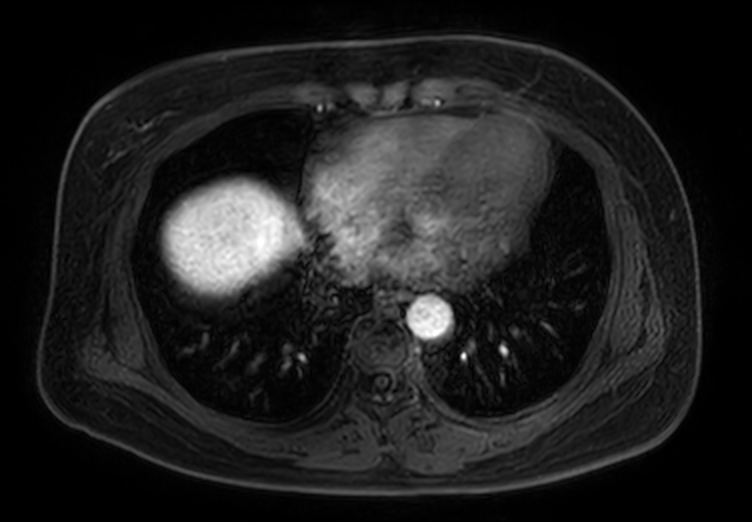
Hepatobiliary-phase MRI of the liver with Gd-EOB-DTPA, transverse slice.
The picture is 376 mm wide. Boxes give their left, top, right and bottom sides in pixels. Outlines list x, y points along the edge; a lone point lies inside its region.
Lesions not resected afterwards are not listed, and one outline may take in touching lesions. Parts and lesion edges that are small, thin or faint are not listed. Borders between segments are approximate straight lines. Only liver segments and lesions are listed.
Couinaud segment IV is seen at outline (246, 182) (255, 184) (271, 192) (287, 210) (291, 225) (288, 225) (273, 209) (270, 209) (250, 189) (250, 186). Couinaud segment VII occupies outline (200, 278) (249, 278) (249, 279) (245, 283) (242, 283) (239, 287) (232, 289) (231, 291) (204, 291) (203, 289) (198, 289) (197, 287) (194, 287) (191, 283) (188, 283) (186, 281) (186, 280) (199, 280). Couinaud segment VIII: outline (226, 182) (245, 182) (293, 230) (295, 243) (267, 269) (251, 277) (184, 279) (166, 255) (164, 234) (168, 218) (190, 196).
This slice passes through no resected lesion.